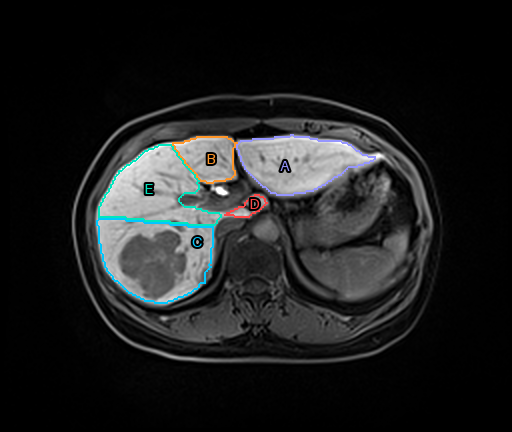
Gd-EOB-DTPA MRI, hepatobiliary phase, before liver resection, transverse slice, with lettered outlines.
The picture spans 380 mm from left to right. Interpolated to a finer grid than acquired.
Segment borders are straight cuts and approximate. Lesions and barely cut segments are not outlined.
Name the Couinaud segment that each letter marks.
A: segment 3
B: segment 4
C: segment 6
D: segment 1
E: segment 5